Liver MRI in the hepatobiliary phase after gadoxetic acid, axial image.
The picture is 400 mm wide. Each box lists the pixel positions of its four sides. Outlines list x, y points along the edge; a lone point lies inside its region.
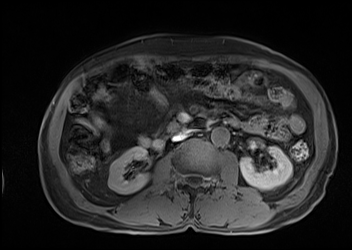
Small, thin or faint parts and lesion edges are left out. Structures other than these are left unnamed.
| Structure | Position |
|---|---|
| right paraspinal muscle group (erector spinae) | left=116, top=194, right=187, bottom=226 |
| left paraspinal muscle group (erector spinae) | left=194, top=189, right=267, bottom=225 |